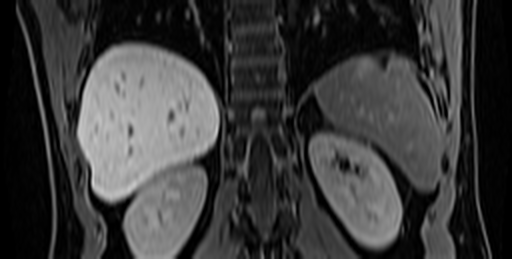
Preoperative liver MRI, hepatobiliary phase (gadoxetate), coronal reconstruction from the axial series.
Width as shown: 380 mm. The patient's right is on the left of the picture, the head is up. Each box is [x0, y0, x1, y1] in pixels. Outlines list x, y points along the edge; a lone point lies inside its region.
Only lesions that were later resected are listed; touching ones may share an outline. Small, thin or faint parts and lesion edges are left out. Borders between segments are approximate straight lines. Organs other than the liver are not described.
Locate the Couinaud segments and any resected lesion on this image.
Segment VI: (131, 134). Segment VII lies at (134, 64).
No lesion that was later resected is cut by this slice.